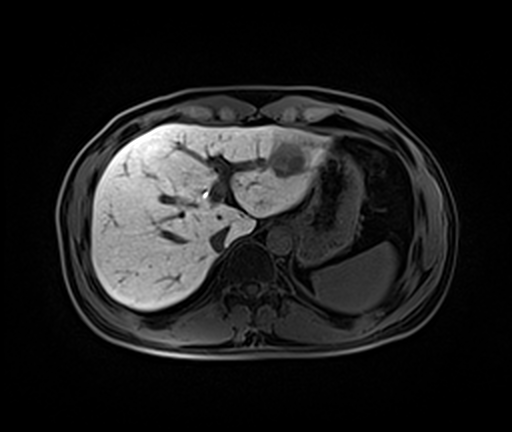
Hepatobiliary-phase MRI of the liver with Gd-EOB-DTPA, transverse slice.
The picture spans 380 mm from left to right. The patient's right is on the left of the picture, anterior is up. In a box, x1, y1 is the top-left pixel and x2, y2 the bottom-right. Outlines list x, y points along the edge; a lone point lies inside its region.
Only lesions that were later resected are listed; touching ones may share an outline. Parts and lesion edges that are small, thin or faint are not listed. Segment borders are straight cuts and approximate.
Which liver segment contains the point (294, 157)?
Segment III.
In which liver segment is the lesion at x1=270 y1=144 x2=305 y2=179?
Segment III.
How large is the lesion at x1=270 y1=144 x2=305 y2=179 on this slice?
About 28 mm.
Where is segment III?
Outline 262,126 309,130 331,138 323,165 307,186 303,201 287,211 267,217 248,213 234,199 230,180 238,172 265,168 268,162 265,159 230,161 220,149 220,128.
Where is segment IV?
Outline 166,124 219,128 221,155 210,155 207,158 207,165 217,170 221,176 213,190 213,193 223,200 219,207 214,207 130,145 136,138.
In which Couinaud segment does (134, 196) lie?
Segment VIII.
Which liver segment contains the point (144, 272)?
Segment VII.
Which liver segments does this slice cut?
Segments I, III, IV, VII and VIII.